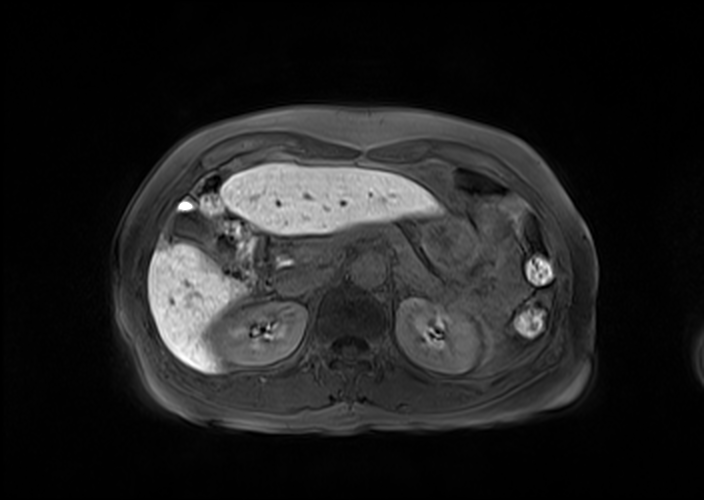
Liver MRI in the hepatobiliary phase after gadoxetic acid, transverse slice.
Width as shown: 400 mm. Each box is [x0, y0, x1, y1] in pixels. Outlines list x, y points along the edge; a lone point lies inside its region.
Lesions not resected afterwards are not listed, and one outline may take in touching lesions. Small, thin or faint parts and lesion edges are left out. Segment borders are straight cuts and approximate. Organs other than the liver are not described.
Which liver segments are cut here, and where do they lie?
Segment III (left lateral section, inferior) occupies [220, 164, 441, 233]. Segment V (right anterior section, inferior) occupies [148, 244, 241, 301]. Segment VI (right posterior section, inferior) occupies outline 236,294 241,295 226,303 203,332 203,343 215,360 215,371 192,367 164,343 150,302.